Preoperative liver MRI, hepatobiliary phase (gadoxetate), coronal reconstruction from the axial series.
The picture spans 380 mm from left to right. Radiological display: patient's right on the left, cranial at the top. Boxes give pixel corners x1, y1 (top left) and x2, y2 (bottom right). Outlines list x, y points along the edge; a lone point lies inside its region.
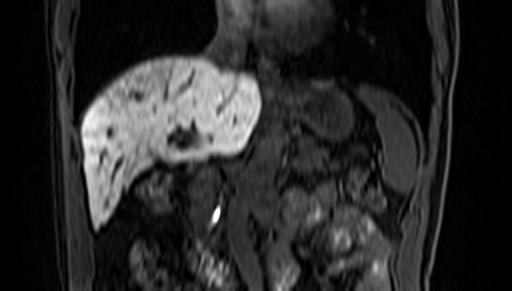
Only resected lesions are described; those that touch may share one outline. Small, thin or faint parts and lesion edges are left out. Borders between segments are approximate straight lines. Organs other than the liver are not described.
On this slice:
- Segment I (caudate lobe): outline 234,73 245,73 247,77 253,77 259,90 261,107 243,148 236,149 234,153 225,153 223,149 214,148 212,126
- Segment V (right anterior section, inferior): outline 82,129 170,129 167,144 177,150 198,146 198,130 211,129 209,140 213,142 213,148 204,157 152,161 123,187 109,217 94,225 84,172
- Segment VIII (right anterior section, superior): outline 154,57 203,57 219,73 225,73 225,95 211,128 197,129 194,124 189,128 172,129 82,128 92,102 109,85 130,69 134,69 136,65 152,61